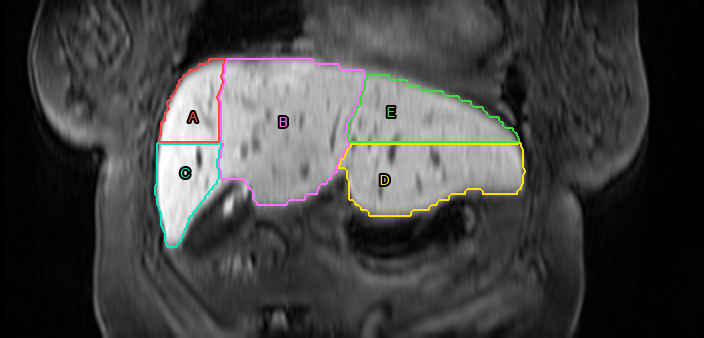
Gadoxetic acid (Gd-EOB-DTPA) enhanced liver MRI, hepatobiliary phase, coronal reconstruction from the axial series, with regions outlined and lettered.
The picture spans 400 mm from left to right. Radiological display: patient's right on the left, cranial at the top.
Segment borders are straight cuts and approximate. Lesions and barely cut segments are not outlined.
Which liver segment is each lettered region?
A: Couinaud segment VIII
B: Couinaud segment IV
C: Couinaud segment V
D: Couinaud segment III
E: Couinaud segment II